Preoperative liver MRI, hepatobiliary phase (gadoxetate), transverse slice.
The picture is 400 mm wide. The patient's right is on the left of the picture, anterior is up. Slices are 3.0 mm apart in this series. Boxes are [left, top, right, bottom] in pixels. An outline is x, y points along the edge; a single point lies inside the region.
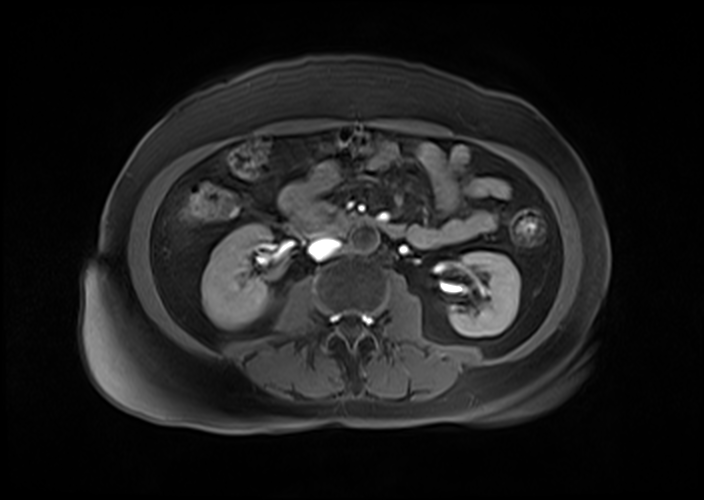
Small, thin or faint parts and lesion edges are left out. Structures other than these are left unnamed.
On this slice:
- Right paraspinal muscle group: outline 286,344 293,344 298,350 307,348 310,366 315,366 316,356 327,350 337,362 345,385 325,397 310,397 297,389 284,387 282,391 258,379 250,369 250,362 264,350 279,350
- Left paraspinal muscle group: outline 402,346 423,350 426,356 437,354 457,362 459,371 455,379 427,399 412,397 409,389 403,395 376,393 370,389 366,373 372,356 383,350 386,358 393,358 396,348